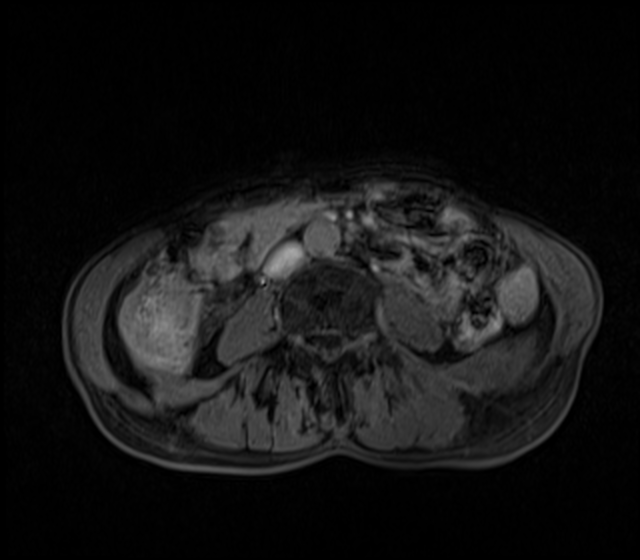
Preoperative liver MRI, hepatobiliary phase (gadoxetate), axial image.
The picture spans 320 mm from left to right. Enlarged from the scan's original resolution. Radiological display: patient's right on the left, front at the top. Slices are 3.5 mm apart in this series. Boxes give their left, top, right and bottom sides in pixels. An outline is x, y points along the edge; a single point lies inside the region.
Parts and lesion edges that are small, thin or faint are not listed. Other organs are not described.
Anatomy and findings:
- Right paraspinal muscle group (erector spinae): left=188, top=380, right=317, bottom=451
- Left paraspinal muscle group (erector spinae): left=354, top=378, right=463, bottom=447